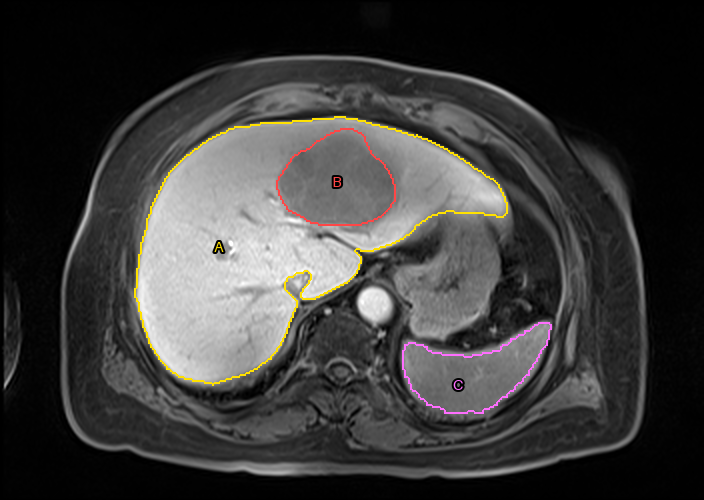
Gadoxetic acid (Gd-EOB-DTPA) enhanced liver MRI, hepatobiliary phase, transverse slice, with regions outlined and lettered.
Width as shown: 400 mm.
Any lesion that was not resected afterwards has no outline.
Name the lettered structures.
A: liver
B: lesion (later resected)
C: spleen